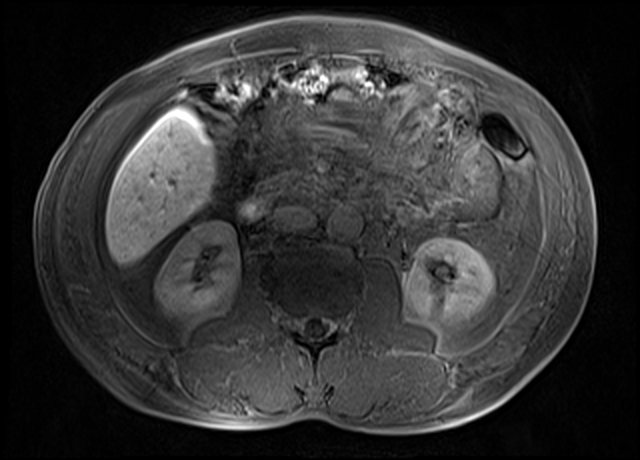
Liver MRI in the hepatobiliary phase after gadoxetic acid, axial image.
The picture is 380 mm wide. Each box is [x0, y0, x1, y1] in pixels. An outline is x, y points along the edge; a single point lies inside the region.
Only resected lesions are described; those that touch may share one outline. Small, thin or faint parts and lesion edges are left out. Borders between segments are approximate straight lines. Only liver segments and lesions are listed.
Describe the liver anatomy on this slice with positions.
Segment V (right anterior section, inferior) occupies outline 176,110 197,120 211,146 213,179 207,197 202,201 114,187 120,166 136,144 160,118. Segment VI (right posterior section, inferior): outline 112,186 150,196 201,200 201,203 143,255 133,261 118,261 110,251 106,235 106,212.
No lesion that was later resected is cut by this slice.